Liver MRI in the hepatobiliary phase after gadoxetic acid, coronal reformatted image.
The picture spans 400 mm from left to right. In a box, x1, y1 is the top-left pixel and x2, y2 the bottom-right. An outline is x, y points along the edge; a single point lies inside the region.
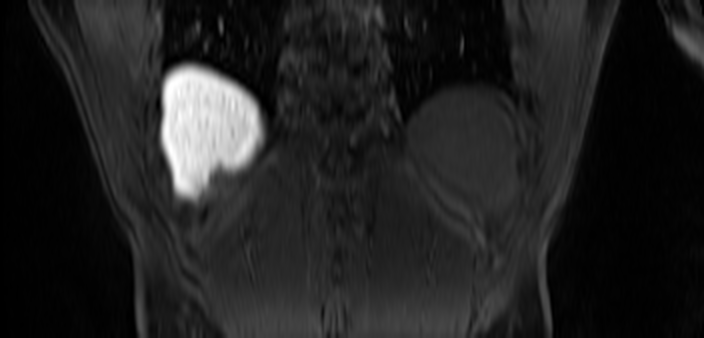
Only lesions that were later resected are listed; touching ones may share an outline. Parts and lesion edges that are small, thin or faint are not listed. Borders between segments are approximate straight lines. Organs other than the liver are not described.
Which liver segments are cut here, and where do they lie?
S6 occupies x1=162 y1=137 x2=263 y2=194. S7: x1=160 y1=58 x2=263 y2=136. The liver lesion lies at x1=208 y1=158 x2=245 y2=189, longest diameter 22 mm here, darker than the surrounding parenchyma.